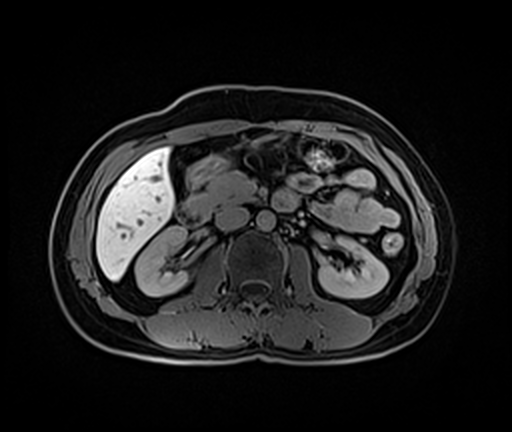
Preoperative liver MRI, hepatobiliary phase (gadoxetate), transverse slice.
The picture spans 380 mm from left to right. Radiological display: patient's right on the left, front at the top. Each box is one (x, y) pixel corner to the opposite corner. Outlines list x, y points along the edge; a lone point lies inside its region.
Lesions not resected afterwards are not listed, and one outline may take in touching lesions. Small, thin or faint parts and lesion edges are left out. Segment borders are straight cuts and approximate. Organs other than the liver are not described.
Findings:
- Segment V: (100, 148) to (173, 221)
- Segment VI: (96, 220) to (165, 279)